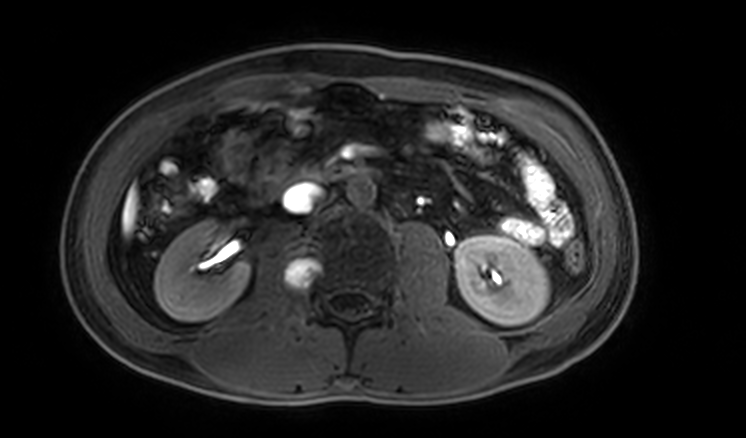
Gadoxetic acid (Gd-EOB-DTPA) enhanced liver MRI, hepatobiliary phase, axial slice.
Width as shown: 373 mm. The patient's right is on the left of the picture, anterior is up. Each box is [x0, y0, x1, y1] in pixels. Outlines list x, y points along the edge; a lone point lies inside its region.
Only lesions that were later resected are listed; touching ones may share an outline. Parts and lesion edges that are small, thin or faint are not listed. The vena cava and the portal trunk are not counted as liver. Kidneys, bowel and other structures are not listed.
On this slice:
- Liver: [122, 186, 135, 239]
- Right paraspinal musculature: [190, 298, 345, 397]
- Left paraspinal musculature: [352, 306, 507, 395]
This slice passes through no resected lesion.